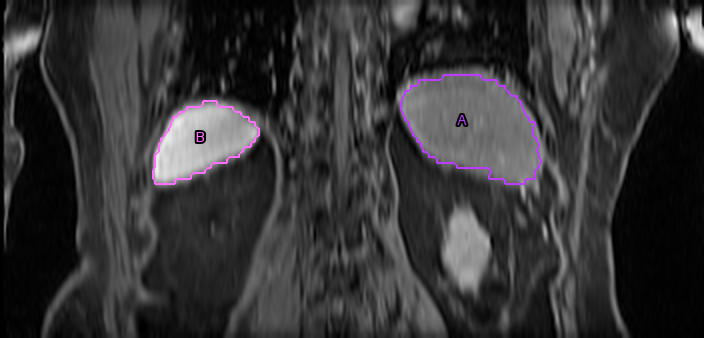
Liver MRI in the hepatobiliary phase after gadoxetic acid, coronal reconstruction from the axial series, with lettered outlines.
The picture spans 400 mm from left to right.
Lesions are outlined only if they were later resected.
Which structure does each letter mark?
A: spleen
B: liver